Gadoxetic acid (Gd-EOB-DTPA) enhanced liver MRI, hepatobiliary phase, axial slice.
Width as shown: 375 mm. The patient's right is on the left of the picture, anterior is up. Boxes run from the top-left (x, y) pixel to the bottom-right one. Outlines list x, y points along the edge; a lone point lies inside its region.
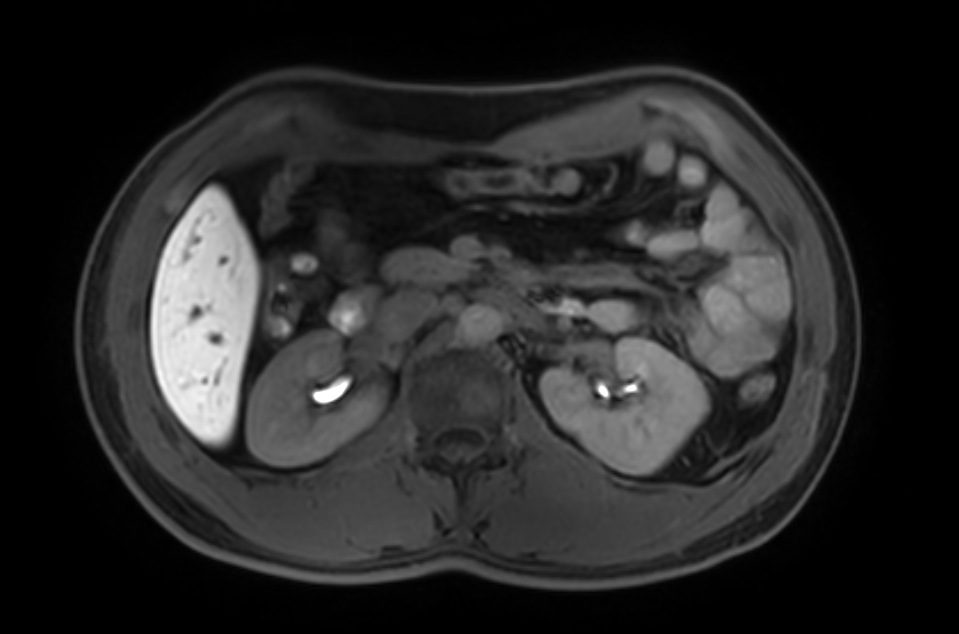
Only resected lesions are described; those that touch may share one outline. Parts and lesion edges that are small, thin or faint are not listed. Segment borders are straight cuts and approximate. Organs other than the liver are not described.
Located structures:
- Couinaud segment V: (151, 187) to (257, 373)
- Couinaud segment VI: (155, 372) to (241, 442)